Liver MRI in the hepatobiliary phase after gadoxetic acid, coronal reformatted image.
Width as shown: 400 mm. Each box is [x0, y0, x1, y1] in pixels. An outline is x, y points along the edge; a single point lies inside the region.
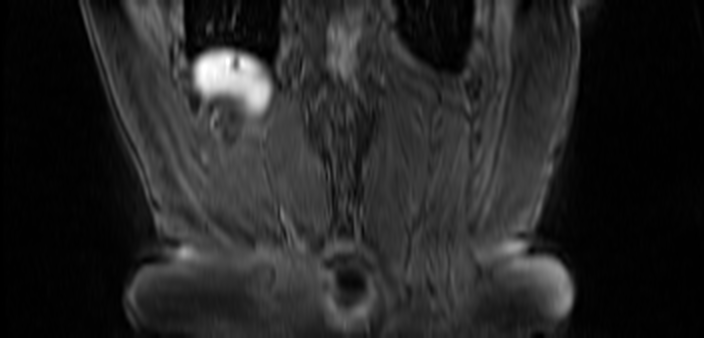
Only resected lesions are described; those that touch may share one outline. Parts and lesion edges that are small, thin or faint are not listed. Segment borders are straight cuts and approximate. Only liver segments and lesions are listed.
On this slice:
- Segment VII: (221, 71)